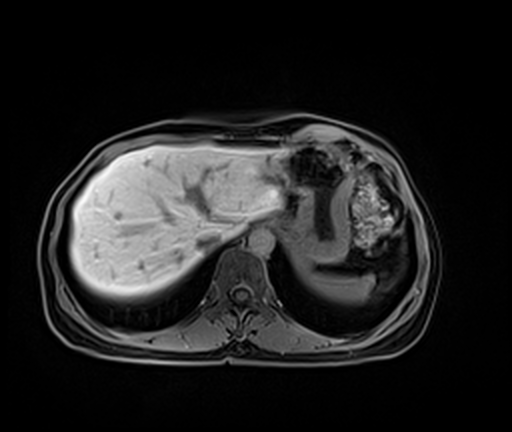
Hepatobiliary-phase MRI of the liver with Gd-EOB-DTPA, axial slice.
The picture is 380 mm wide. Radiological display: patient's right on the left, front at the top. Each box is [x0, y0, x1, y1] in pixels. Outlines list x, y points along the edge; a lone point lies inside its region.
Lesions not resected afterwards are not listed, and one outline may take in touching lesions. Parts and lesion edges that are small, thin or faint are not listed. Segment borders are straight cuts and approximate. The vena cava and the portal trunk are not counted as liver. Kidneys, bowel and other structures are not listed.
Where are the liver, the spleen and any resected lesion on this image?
Liver: outline 150,146 279,150 281,155 267,162 261,179 277,192 281,203 279,207 246,221 245,227 229,239 204,233 195,244 201,254 199,259 171,283 149,293 102,293 90,287 80,277 72,261 70,244 74,233 74,206 90,180 105,170 116,158. The spleen occupies outline 312,274 321,274 328,278 359,278 371,274 375,278 375,285 361,301 332,301 308,285 308,278.